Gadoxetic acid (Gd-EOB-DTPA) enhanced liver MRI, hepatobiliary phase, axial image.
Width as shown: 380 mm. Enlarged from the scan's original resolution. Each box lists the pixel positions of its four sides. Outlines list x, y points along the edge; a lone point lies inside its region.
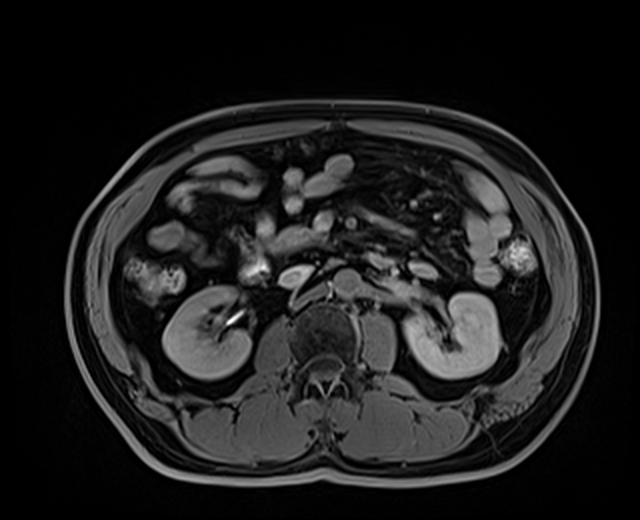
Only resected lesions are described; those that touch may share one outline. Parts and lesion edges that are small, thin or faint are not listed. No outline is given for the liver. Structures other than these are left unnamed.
{"right paraspinal muscle group": "outline (270, 390) (289, 392) (285, 409) (292, 416) (306, 400) (317, 404) (307, 432) (311, 443) (299, 455) (224, 457) (188, 433) (192, 418) (208, 408) (233, 410) (235, 426) (240, 406)", "left paraspinal muscle group": "outline (374, 390) (424, 408) (453, 410) (463, 422) (461, 439) (453, 447) (429, 457) (386, 459) (346, 453) (340, 447) (342, 434) (336, 431) (332, 419) (334, 402) (353, 400) (361, 404) (366, 392)"}